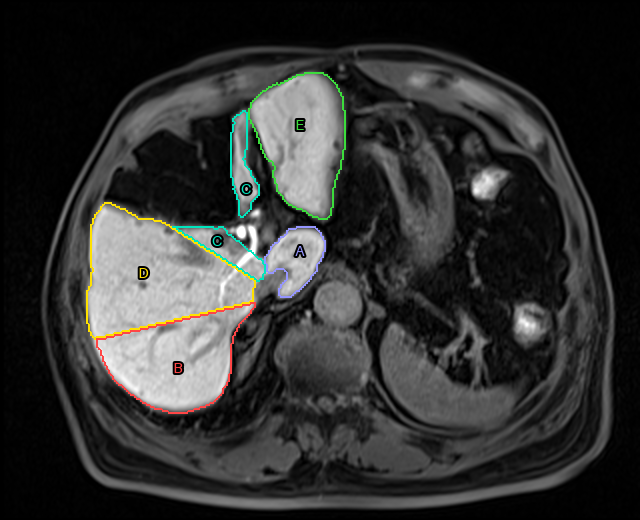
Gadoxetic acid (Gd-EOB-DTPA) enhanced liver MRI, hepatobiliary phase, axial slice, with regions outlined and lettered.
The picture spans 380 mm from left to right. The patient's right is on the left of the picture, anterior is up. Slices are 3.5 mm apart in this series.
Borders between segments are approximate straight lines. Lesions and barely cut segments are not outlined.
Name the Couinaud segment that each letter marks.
A: segment 1
B: segment 7
C: segment 4
D: segment 8
E: segment 3